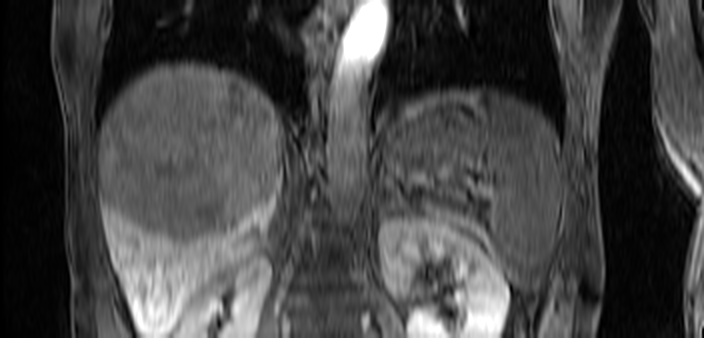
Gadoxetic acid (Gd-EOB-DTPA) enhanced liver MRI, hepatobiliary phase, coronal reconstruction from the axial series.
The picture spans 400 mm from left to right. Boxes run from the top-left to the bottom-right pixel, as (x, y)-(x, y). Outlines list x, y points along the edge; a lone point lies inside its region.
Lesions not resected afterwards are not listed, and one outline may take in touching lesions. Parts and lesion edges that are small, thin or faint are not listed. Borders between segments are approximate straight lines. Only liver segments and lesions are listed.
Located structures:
- S6: outline (102, 201) (277, 201) (277, 209) (259, 239) (263, 252) (240, 263) (221, 263) (212, 279) (191, 291) (193, 299) (169, 337) (138, 337) (128, 297) (112, 267) (100, 220)
- S7: outline (165, 63) (212, 63) (215, 69) (236, 74) (245, 85) (257, 85) (267, 96) (271, 109) (285, 122) (279, 143) (281, 188) (275, 191) (277, 200) (98, 199) (100, 117) (128, 85) (136, 85) (143, 74) (162, 69)
- Liver lesion: outline (165, 63) (224, 69) (281, 122) (271, 143) (275, 178) (267, 204) (237, 221) (222, 242) (151, 242) (100, 194) (100, 117) (111, 100); located in S7, extending into S6; longest diameter 110 mm here; darker than the surrounding parenchyma